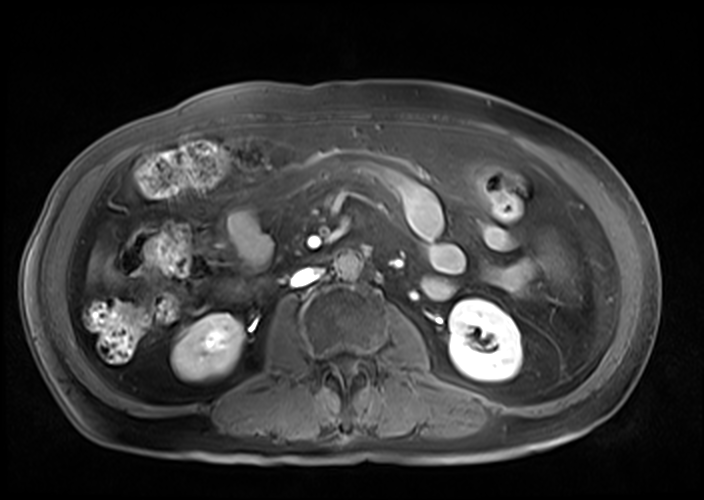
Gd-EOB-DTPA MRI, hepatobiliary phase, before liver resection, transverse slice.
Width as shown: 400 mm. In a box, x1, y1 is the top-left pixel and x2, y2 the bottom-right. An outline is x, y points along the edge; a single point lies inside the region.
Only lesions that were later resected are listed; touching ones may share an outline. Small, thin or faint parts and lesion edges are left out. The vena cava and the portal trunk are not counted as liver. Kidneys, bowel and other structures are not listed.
Spleen: x1=540 y1=232 x2=577 y2=289. The right paraspinal muscle group (erector spinae) is seen at x1=212 y1=378 x2=337 y2=437. Left paraspinal muscle group (erector spinae): x1=354 y1=378 x2=483 y2=437.
This slice passes through no resected lesion.